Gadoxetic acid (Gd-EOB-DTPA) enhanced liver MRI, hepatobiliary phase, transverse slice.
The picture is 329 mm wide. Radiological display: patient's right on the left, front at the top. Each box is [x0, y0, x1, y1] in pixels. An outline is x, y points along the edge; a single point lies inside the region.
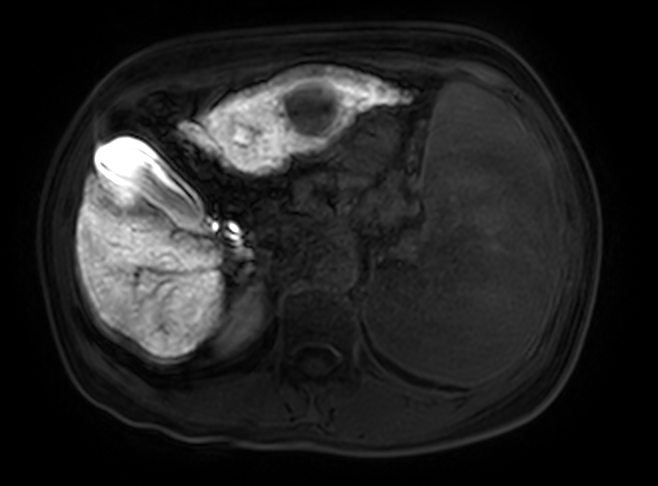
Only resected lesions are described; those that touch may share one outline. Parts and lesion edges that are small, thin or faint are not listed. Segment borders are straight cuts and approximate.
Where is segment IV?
Outline 184,120 193,120 197,122 207,132 207,135 211,136 211,141 216,146 219,146 221,155 219,157 217,155 208,155 208,152 204,151 201,147 190,145 184,132 178,129.
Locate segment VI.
Outline 220,256 223,307 217,325 195,351 179,357 154,355 106,325 96,315 82,287 82,280.
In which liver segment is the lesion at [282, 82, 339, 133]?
Segment III.
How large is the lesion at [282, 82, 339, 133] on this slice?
About 30 mm.
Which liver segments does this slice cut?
Segments III, IV, V and VI.
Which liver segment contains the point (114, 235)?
Segment V.